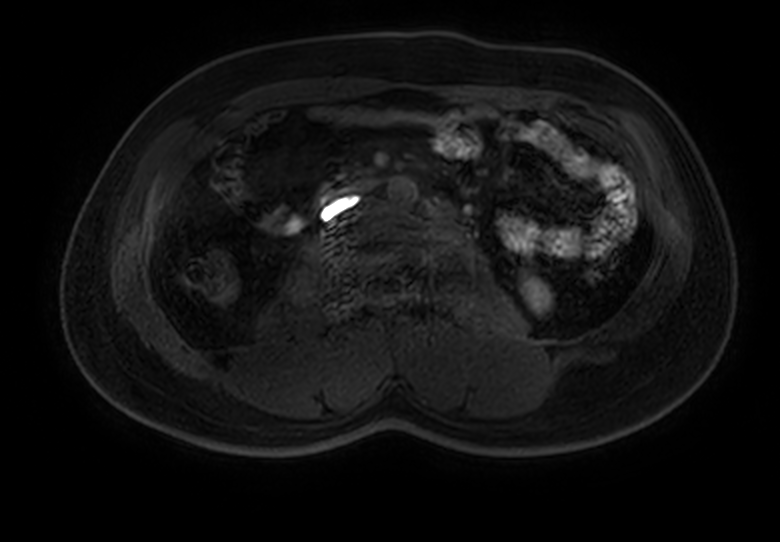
Hepatobiliary-phase MRI of the liver with Gd-EOB-DTPA, axial slice.
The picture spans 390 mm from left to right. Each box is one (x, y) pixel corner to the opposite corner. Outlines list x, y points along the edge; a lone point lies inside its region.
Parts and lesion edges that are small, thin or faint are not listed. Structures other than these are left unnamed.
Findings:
- Right paraspinal muscle group: (224, 320) to (391, 415)
- Left paraspinal muscle group: (400, 316) to (549, 417)